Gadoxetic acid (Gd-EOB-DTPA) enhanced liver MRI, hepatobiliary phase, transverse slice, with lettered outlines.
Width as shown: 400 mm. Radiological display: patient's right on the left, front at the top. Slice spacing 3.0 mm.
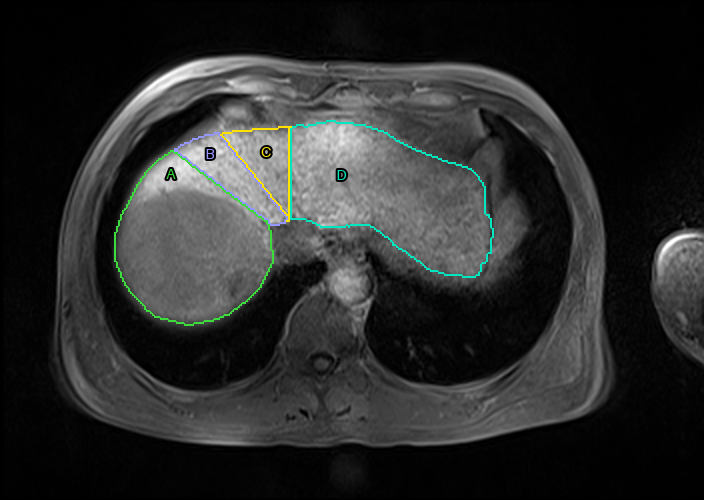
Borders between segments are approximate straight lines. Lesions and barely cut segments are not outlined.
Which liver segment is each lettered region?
A: segment VII
B: segment VIII
C: segment IV
D: segment II